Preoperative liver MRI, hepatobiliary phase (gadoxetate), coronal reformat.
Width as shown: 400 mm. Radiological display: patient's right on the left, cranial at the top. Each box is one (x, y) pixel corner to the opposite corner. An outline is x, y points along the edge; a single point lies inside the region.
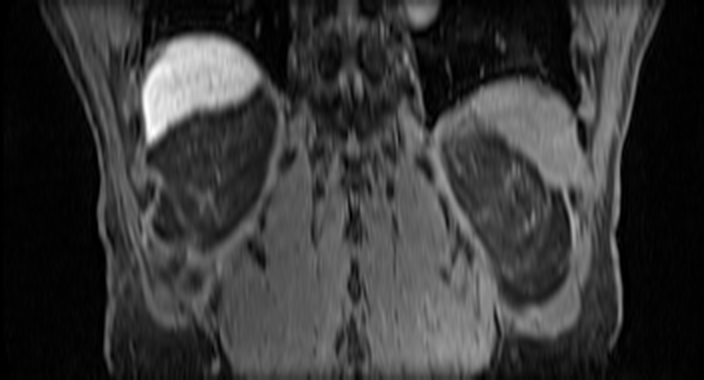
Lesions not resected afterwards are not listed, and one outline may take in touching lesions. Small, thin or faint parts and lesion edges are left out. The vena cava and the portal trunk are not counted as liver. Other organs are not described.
The liver occupies outline 191,32 204,32 207,37 230,37 233,42 238,42 255,59 255,83 248,94 235,99 232,105 196,105 190,115 175,120 172,126 165,128 159,141 147,147 144,141 144,91 148,69 165,42 176,42. The spleen lies at outline 507,84 520,84 559,112 571,143 560,168 533,157 518,141 508,141 504,131 480,120 480,106 472,101 489,90 504,90.